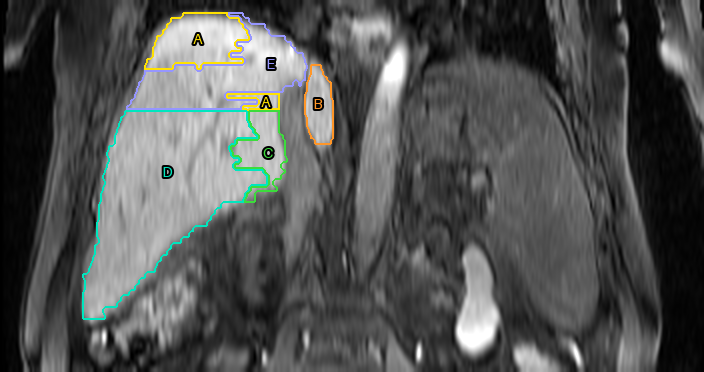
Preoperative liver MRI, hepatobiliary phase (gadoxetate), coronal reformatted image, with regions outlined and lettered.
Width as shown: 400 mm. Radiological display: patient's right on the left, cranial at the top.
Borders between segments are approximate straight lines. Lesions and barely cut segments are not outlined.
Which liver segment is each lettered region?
A: Couinaud segment VIII
B: Couinaud segment I
C: Couinaud segment V
D: Couinaud segment VI
E: Couinaud segment VII